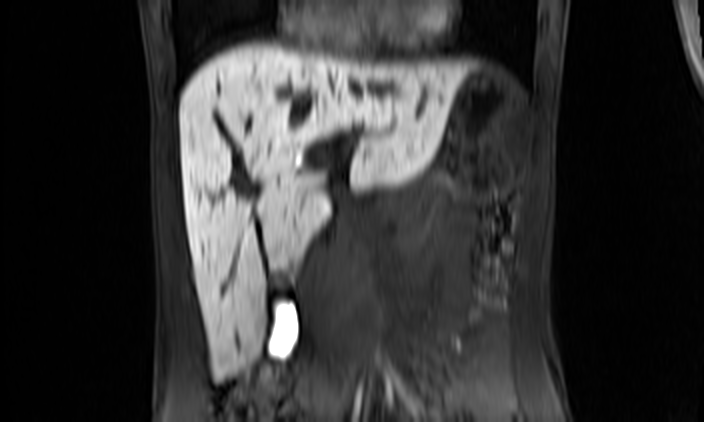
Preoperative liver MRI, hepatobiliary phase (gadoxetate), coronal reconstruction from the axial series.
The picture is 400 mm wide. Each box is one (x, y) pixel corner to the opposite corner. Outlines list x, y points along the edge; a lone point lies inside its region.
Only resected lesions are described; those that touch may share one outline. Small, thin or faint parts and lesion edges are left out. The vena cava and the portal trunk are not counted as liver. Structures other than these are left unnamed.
The liver occupies outline 239,42 385,63 481,61 463,75 437,156 406,189 349,189 358,146 349,143 345,172 327,191 333,204 325,225 299,259 299,283 281,289 273,268 267,275 271,336 263,357 229,368 230,379 211,384 212,349 184,230 176,106 196,69.
No lesion that was later resected is cut by this slice.